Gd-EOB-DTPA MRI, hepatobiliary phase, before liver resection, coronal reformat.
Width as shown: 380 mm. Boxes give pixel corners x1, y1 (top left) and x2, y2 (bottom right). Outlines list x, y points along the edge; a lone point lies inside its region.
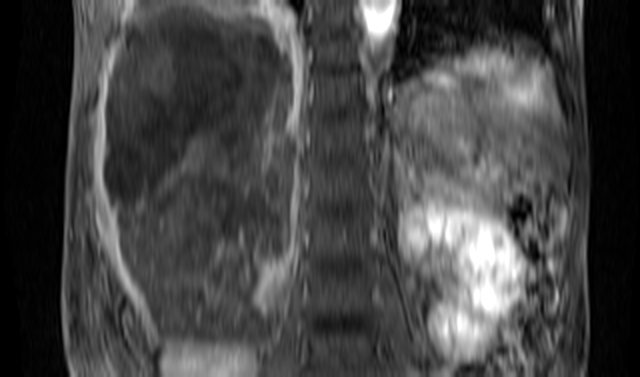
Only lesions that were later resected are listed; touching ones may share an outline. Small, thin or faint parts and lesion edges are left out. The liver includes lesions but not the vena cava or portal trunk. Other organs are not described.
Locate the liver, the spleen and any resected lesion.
The liver occupies box x1=90 y1=0 x2=305 y2=352 and point (487, 67). The spleen lies at x1=458 y1=106 x2=569 y2=182. The focal liver lesion occupies x1=98 y1=0 x2=303 y2=352, longest diameter 223 mm here, hypointense relative to the liver.